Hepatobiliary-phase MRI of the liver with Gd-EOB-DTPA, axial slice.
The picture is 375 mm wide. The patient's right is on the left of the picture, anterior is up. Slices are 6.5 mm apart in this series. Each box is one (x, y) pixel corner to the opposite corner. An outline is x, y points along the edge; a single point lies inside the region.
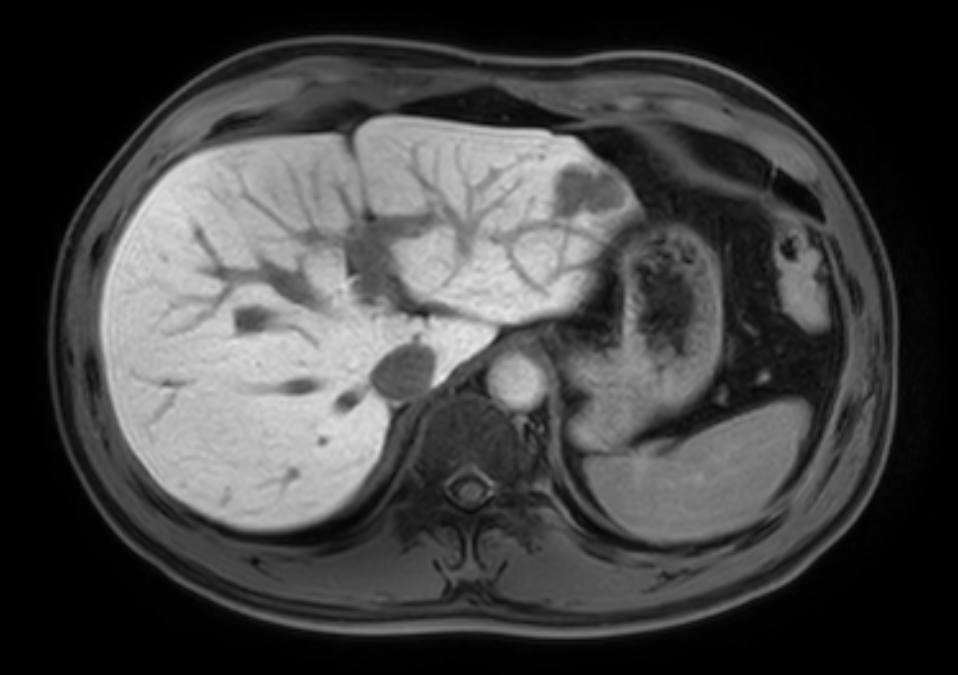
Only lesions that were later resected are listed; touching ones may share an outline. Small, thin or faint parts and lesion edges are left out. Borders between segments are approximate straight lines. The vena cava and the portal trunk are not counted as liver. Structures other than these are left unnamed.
On this slice:
- Liver: (101, 116) to (629, 528)
- Spleen: (584, 396) to (810, 540)
- Liver lesion: (553, 163) to (626, 218); in segment 3; measuring 30 mm on this slice; hypointense relative to the liver